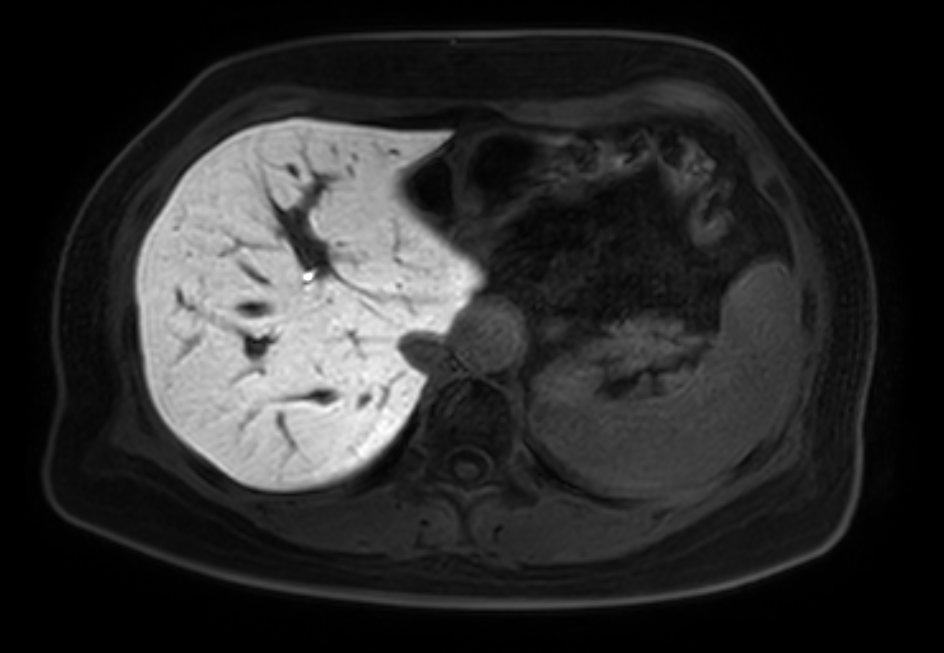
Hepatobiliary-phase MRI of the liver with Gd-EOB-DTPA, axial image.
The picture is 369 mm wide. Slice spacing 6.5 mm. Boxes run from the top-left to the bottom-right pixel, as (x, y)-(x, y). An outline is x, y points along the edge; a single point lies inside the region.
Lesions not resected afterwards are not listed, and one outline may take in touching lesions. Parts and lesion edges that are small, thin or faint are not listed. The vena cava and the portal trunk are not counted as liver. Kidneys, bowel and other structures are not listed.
Anatomy and findings:
- Liver: outline (294, 119) (442, 134) (439, 144) (400, 172) (397, 193) (413, 217) (469, 265) (475, 282) (447, 330) (407, 329) (400, 337) (401, 356) (423, 381) (392, 436) (341, 472) (313, 482) (272, 486) (226, 471) (171, 427) (157, 409) (142, 343) (139, 268) (153, 225) (195, 163) (239, 133)
- Spleen: outline (757, 267) (779, 267) (787, 279) (792, 341) (771, 414) (740, 450) (698, 479) (659, 487) (590, 482) (550, 452) (534, 420) (539, 401) (639, 403) (682, 387) (695, 375) (702, 356) (718, 344) (733, 286)
- Right paraspinal muscle group: (380, 522)
- Left paraspinal muscle group: (553, 525)
No resected lesion lies on this slice.